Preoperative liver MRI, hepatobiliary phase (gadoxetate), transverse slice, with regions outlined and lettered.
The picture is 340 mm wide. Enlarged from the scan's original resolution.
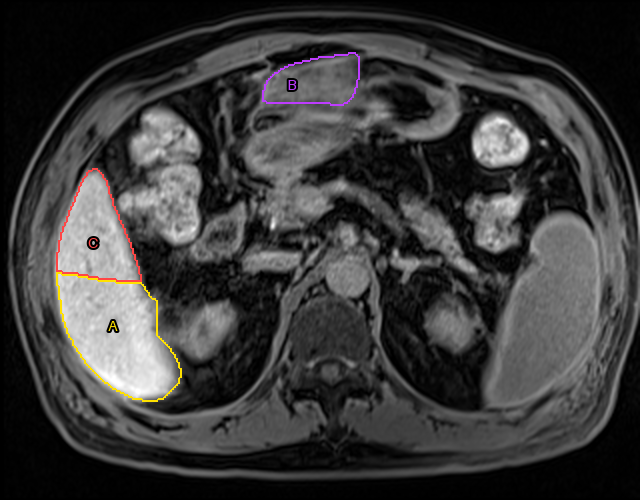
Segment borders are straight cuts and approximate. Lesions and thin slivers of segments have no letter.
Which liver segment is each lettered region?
A: segment VI
B: segment III
C: segment V